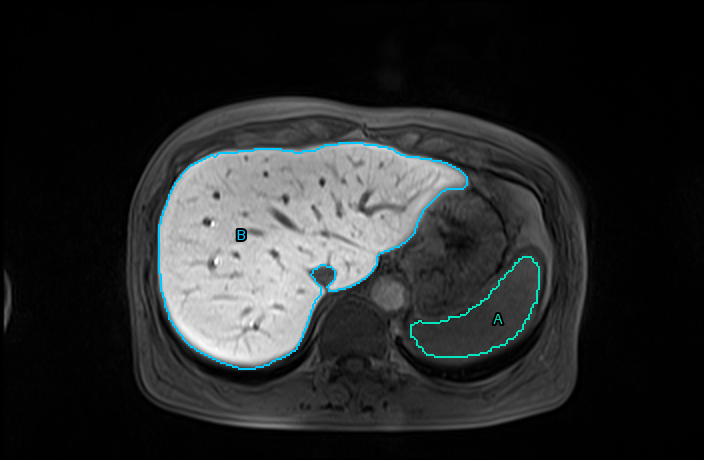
Liver MRI in the hepatobiliary phase after gadoxetic acid, transverse slice, with regions outlined and lettered.
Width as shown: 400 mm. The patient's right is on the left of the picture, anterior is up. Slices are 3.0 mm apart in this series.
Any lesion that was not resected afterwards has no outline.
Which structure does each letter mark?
A: spleen
B: liver